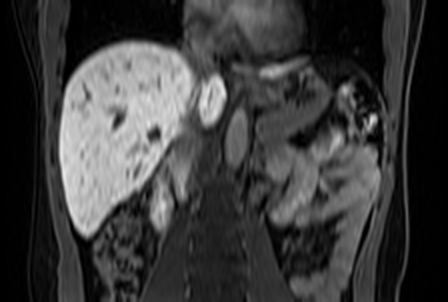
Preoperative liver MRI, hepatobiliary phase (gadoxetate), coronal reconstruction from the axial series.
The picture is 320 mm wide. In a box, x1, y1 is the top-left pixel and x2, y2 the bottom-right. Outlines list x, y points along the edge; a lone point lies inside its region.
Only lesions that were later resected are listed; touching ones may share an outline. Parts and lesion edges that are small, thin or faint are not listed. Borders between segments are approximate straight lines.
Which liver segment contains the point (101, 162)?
Segment 6.
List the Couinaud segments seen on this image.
Segments 1, 2, 5, 6, 7 and 8.
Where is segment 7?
Outline 69,84 82,84 89,99 111,116 62,116 64,97.
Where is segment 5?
Outline 123,117 179,118 179,124 169,133 162,133 160,129 147,131 149,143 165,143 159,158 155,160 152,167 149,163 144,162 134,135 130,133 126,125 122,124.